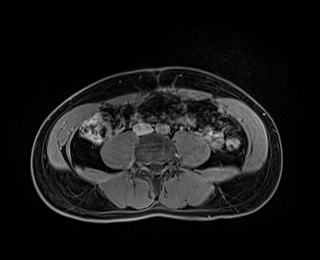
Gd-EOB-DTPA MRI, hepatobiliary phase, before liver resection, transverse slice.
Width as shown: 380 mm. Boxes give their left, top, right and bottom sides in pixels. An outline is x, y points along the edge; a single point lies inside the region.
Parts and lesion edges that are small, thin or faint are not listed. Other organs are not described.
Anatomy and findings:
- Right back muscle group (paraspinal): left=102, top=174, right=150, bottom=206
- Left back muscle group (paraspinal): left=162, top=172, right=212, bottom=207